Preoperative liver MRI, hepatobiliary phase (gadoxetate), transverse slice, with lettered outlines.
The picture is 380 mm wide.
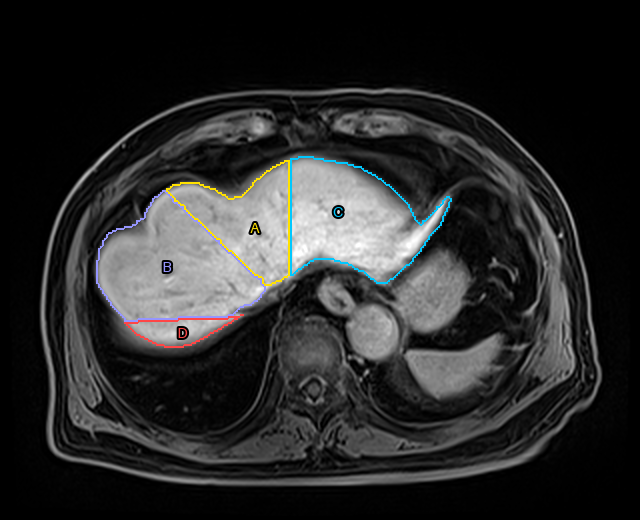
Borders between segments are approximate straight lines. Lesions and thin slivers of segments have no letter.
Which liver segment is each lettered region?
A: S4
B: S8
C: S2
D: S7